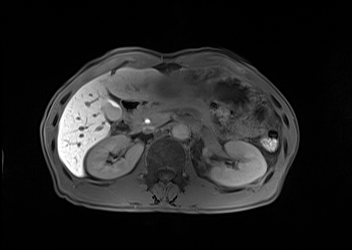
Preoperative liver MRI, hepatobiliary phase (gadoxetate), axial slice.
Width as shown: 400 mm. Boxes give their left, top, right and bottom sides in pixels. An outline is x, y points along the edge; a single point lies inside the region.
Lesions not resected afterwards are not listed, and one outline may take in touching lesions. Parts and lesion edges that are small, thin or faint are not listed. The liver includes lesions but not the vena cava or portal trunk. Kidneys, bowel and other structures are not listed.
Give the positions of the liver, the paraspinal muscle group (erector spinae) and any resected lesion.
The liver is seen at outline (124, 67) (155, 69) (167, 75) (175, 75) (191, 81) (190, 85) (196, 90) (188, 100) (168, 101) (119, 98) (106, 88) (100, 110) (110, 127) (110, 133) (88, 149) (83, 157) (85, 176) (77, 176) (58, 154) (59, 120) (71, 97) (83, 85) (109, 70) (114, 75) (117, 69). The right paraspinal muscle group (erector spinae) lies at outline (115, 182) (136, 183) (145, 185) (147, 189) (152, 184) (157, 184) (160, 186) (161, 195) (159, 197) (152, 195) (152, 200) (146, 204) (138, 201) (113, 203) (96, 200) (80, 188) (84, 184) (107, 187) (110, 183). The left paraspinal muscle group (erector spinae) lies at outline (174, 185) (178, 186) (181, 191) (194, 185) (207, 185) (215, 187) (221, 193) (245, 190) (250, 195) (244, 201) (232, 204) (180, 205) (174, 203) (174, 199) (170, 199) (167, 195) (169, 187). Focal liver lesion: outline (167, 75) (175, 75) (181, 77) (183, 80) (189, 80) (192, 83) (169, 98) (158, 98) (152, 94) (150, 86) (154, 80), longest diameter 50 mm here, darker than the surrounding parenchyma.